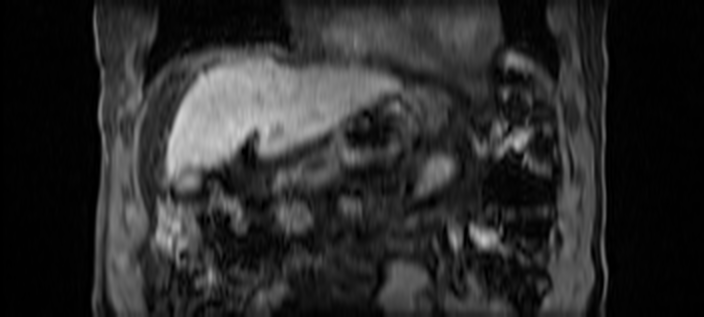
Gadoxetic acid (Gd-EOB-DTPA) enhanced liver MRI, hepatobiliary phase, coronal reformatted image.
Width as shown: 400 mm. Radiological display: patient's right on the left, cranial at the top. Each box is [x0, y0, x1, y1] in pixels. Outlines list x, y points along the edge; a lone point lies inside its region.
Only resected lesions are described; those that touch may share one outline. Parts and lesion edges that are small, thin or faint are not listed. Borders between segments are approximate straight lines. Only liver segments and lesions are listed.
Segment 2 occupies outline 325,63 358,63 361,69 380,69 397,80 397,88 390,94 379,94 370,105 361,105 358,110 298,110 324,88. Segment 3: outline 291,111 351,111 351,114 341,115 334,126 329,126 318,136 309,136 306,142 297,142 282,152 261,152 260,132 274,127. Segment 4 is seen at outline 245,58 270,58 281,69 318,69 322,63 323,88 266,131 251,131 228,163 209,168 185,157 183,172 174,173 168,163 168,144 188,91 201,74 220,69 223,63 243,63.